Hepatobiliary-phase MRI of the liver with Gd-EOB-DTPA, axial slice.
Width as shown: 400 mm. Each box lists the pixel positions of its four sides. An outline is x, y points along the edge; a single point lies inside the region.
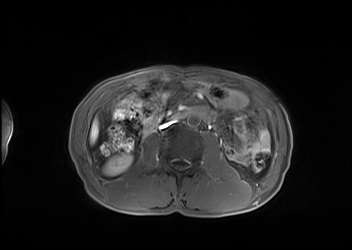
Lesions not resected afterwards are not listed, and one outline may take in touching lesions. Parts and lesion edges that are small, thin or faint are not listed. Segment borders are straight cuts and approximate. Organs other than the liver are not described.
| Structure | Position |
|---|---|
| segment 6 | outline (94, 120) (96, 121) (97, 120) (99, 122) (99, 130) (95, 142) (92, 145) (91, 145) (90, 144) (90, 130) |